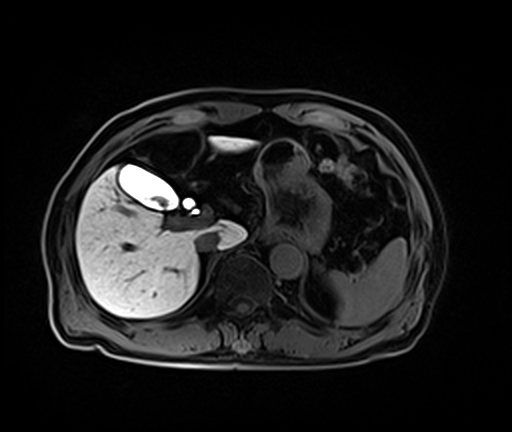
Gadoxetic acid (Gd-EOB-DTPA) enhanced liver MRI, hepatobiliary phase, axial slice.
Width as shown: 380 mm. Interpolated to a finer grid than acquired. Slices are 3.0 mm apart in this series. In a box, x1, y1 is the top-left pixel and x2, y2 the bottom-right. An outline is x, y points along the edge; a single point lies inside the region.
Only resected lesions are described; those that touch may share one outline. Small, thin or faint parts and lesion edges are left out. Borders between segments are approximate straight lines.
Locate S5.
Outline 112,168 115,170 113,189 118,194 125,196 130,204 159,214 159,227 164,232 197,232 193,245 76,247 78,216 86,192 104,172.
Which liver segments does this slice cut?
S1, S3, S5 and S6.
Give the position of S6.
x1=78 y1=246 x2=197 y2=317.
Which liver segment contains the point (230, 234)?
S1.